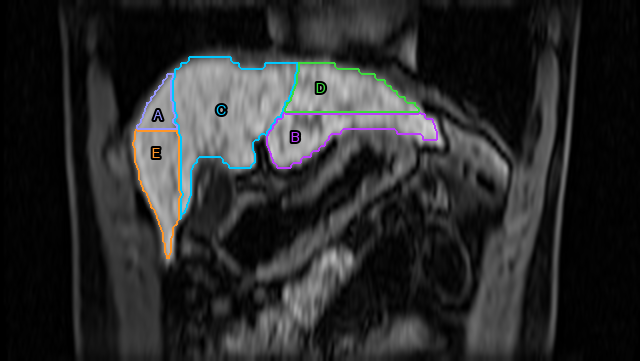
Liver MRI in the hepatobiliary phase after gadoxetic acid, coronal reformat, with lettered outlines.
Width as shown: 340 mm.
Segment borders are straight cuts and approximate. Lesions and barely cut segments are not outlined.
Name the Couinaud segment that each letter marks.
A: S8
B: S3
C: S4
D: S2
E: S5